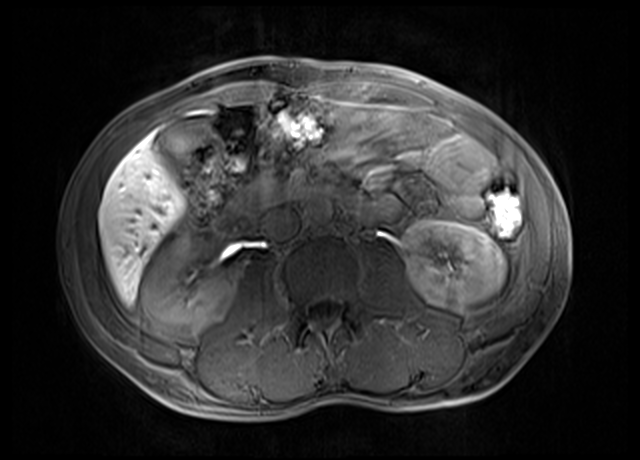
Gadoxetic acid (Gd-EOB-DTPA) enhanced liver MRI, hepatobiliary phase, axial image.
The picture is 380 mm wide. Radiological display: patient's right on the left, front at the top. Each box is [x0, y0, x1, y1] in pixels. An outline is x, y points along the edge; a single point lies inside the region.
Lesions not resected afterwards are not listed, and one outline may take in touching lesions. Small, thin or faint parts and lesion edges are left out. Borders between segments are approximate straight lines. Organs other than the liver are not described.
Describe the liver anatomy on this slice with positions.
Segment V lies at outline 144,140 179,194 179,209 169,219 148,219 115,209 102,211 112,174. Segment VI is seen at outline 108,210 148,220 165,220 157,241 141,266 135,297 129,303 114,283 102,245 100,218 102,212.